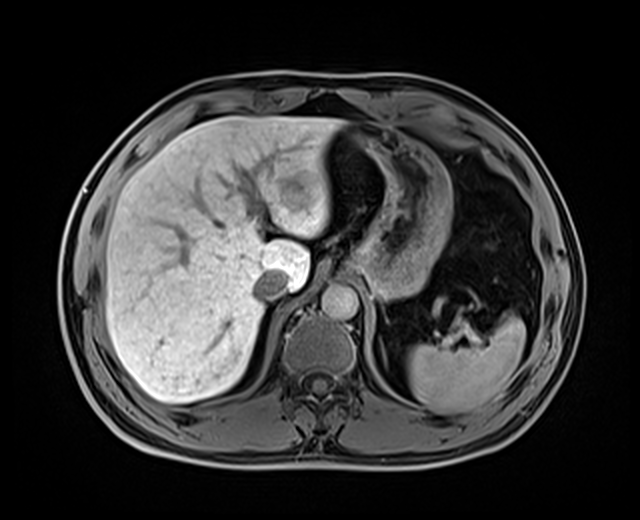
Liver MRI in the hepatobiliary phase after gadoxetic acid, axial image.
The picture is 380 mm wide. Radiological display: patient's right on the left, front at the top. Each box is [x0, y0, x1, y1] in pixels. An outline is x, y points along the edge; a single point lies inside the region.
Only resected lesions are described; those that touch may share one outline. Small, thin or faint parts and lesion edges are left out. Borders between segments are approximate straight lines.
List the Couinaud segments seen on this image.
S1, S2, S4, S7 and S8.
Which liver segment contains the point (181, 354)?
S7.
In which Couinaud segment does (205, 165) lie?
S4.
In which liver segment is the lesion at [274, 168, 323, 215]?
S2.
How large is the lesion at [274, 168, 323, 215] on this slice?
About 31 mm.
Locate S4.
Outline 226,116 247,118 253,173 246,171 243,174 241,191 245,196 247,215 255,220 261,240 255,249 142,169 182,132.
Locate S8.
Outline 138,170 145,170 255,250 261,275 249,291 108,321 108,236 118,198.
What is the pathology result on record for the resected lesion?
Hepatocellular carcinoma.